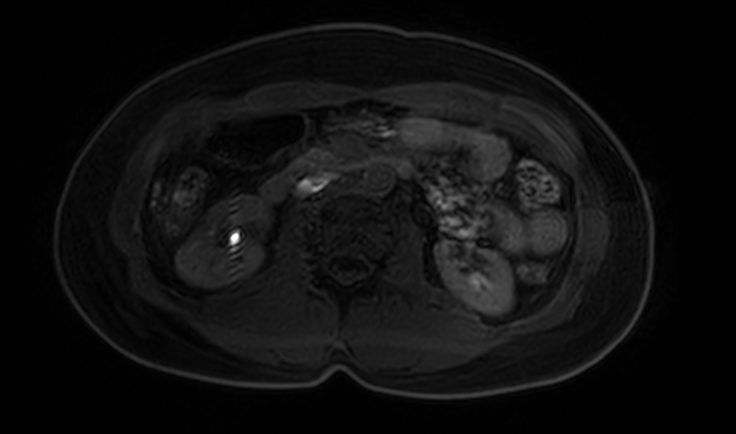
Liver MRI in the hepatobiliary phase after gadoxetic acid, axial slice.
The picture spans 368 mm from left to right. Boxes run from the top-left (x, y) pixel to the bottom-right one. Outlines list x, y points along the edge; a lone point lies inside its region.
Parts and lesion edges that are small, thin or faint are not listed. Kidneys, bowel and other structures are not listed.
The right paraspinal muscle group is seen at outline 294,280 297,289 308,298 333,308 331,343 315,361 264,363 249,355 238,355 212,337 204,323 208,304 237,302 248,294 275,290. The left paraspinal muscle group lies at outline 388,296 405,296 414,304 453,312 458,318 481,326 487,339 477,351 456,359 453,365 413,369 370,367 356,355 346,328 362,304.